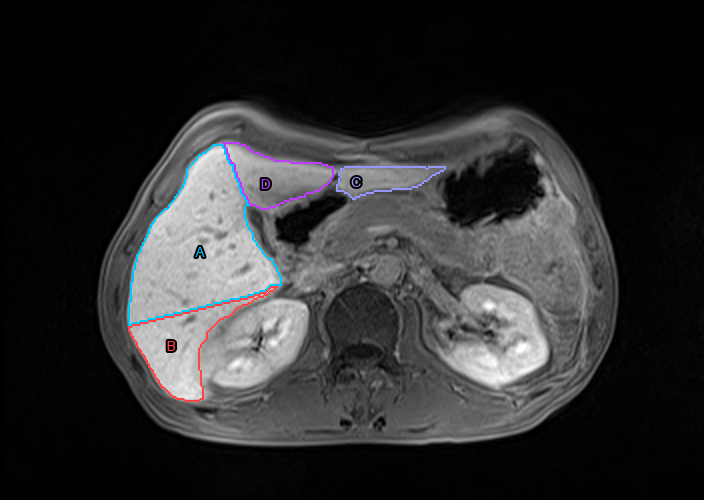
Preoperative liver MRI, hepatobiliary phase (gadoxetate), transverse slice, with lettered outlines.
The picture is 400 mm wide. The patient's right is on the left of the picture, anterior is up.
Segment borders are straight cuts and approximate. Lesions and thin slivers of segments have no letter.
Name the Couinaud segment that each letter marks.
A: segment V
B: segment VI
C: segment III
D: segment IV